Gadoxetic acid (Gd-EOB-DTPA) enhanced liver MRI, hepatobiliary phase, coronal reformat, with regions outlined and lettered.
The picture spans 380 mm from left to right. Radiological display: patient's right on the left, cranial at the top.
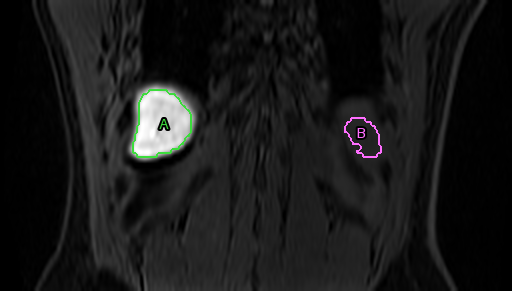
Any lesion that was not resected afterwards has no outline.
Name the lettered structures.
A: liver
B: spleen